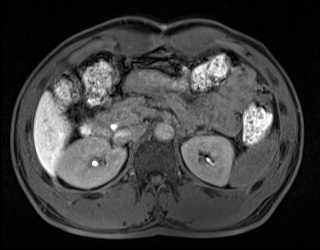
Gadoxetic acid (Gd-EOB-DTPA) enhanced liver MRI, hepatobiliary phase, axial slice.
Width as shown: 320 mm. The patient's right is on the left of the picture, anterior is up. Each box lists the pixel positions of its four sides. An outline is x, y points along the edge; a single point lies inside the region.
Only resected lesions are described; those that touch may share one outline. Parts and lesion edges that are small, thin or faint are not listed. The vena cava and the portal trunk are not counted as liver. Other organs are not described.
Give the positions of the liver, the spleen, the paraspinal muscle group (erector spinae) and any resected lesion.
The liver occupies outline (46, 92) (50, 95) (59, 114) (67, 125) (66, 135) (52, 174) (41, 163) (34, 142) (36, 111) (41, 97). Spleen: outline (273, 133) (277, 135) (277, 144) (270, 161) (262, 173) (244, 185) (231, 185) (233, 165) (236, 160) (251, 149) (261, 145) (266, 139) (271, 137). The right paraspinal muscle group (erector spinae) is seen at outline (119, 188) (129, 188) (133, 191) (137, 202) (140, 202) (146, 194) (151, 195) (152, 208) (143, 220) (135, 224) (127, 224) (124, 221) (120, 226) (100, 227) (88, 224) (75, 215) (73, 205) (78, 200) (96, 200). The left paraspinal muscle group (erector spinae) lies at outline (183, 185) (193, 186) (211, 198) (227, 194) (239, 195) (248, 211) (237, 220) (217, 225) (193, 225) (193, 221) (189, 219) (167, 218) (168, 212) (160, 202) (162, 195) (170, 195) (176, 203).
This slice passes through no resected lesion.